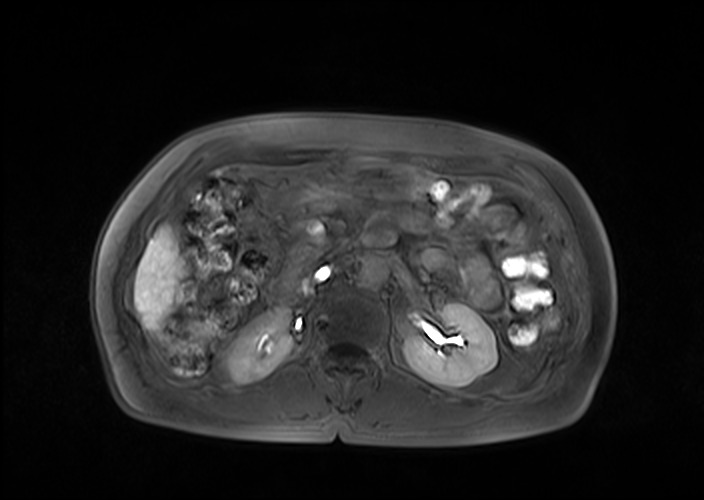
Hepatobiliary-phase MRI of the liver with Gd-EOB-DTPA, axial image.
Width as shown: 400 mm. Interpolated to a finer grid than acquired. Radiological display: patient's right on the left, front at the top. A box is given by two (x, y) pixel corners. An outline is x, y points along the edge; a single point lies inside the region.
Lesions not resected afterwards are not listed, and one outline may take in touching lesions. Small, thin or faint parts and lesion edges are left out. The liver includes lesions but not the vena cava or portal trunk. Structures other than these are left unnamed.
Liver: outline (166, 228) (179, 236) (183, 273) (179, 293) (171, 302) (169, 319) (161, 327) (150, 329) (144, 325) (138, 309) (136, 276) (150, 240). Right paraspinal muscle group (erector spinae): (294, 395). The left paraspinal muscle group (erector spinae) lies at (398, 400).